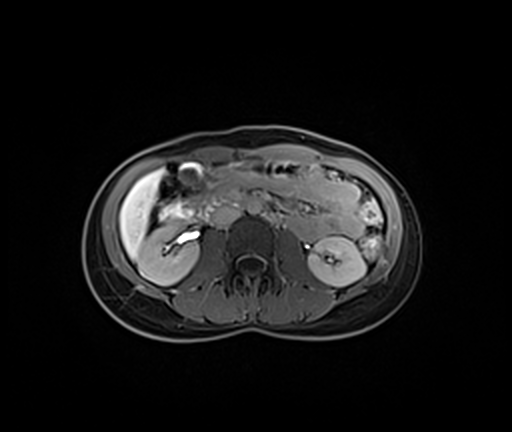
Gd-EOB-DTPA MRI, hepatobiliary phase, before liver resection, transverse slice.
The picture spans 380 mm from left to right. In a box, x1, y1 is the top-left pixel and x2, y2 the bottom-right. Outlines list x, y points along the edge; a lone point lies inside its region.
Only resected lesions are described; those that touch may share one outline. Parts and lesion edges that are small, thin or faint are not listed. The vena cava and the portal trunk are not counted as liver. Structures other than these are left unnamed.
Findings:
- Liver: outline 158,170 161,177 157,182 155,199 147,214 145,233 139,242 137,257 130,257 122,239 120,212 130,190 142,178
- Right paraspinal muscle group: outline 206,282 213,282 214,286 223,286 223,295 226,298 229,298 230,294 245,296 245,319 231,323 214,323 204,317 203,321 198,321 174,309 172,298 176,294 188,290 201,290
- Left paraspinal muscle group: outline 288,284 301,284 306,290 333,292 335,301 327,313 311,321 308,321 305,315 285,323 260,321 260,298 268,290 270,294 279,294
No lesion that was later resected is cut by this slice.